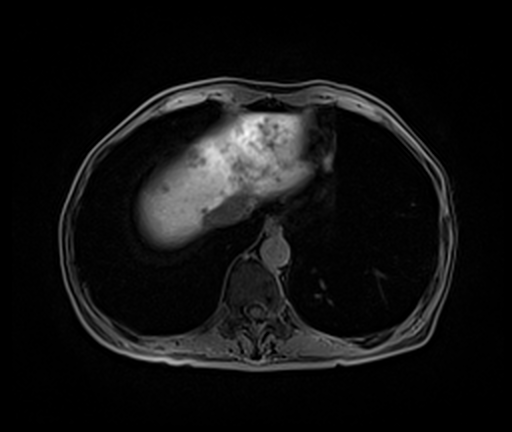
Gadoxetic acid (Gd-EOB-DTPA) enhanced liver MRI, hepatobiliary phase, axial slice.
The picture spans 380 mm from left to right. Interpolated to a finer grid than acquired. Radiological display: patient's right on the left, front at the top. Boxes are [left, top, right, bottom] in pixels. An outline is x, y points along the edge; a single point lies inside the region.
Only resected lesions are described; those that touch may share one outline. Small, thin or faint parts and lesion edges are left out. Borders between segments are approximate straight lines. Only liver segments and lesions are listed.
On this slice:
- Segment 2: outline 246,114 275,114 307,120 309,125 305,130 305,149 301,157 311,162 311,175 283,191 265,195 252,193 247,183 221,195 206,187 202,136
- Segment 4: outline 200,138 203,138 205,187 219,196 217,207 206,205 197,195 162,169 186,147 188,142 197,142
- Segment 7: outline 200,230 201,231 199,233 196,233 193,237 186,239 179,245 154,245 148,241 155,240 156,238 165,238 166,236 187,234 188,232 199,232
- Segment 8: outline 160,170 167,172 209,206 203,229 155,239 146,239 142,235 138,227 140,184
This slice passes through no resected lesion.